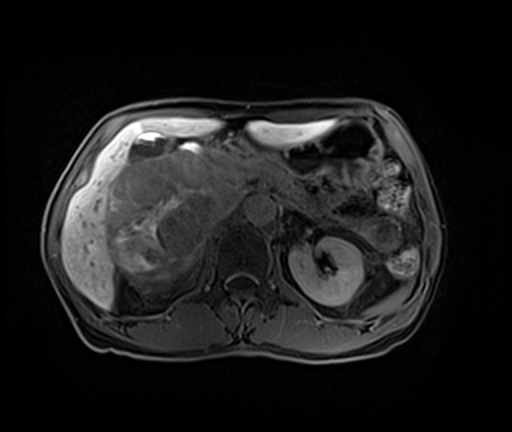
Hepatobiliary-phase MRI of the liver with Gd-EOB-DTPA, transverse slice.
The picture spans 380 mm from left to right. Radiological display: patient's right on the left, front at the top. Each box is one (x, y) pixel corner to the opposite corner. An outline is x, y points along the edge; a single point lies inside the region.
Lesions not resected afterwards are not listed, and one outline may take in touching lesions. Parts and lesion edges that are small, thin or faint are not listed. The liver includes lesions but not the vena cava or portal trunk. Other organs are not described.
{"liver": "(62, 116) to (223, 307) and (248, 118) to (339, 147)", "spleen": "outline 414,280 415,287 403,301 400,301 397,305 394,305 381,313 376,313 375,315 362,315 362,312 365,312 368,308 373,308 380,302 387,300 400,288 403,288 408,282 413,282", "right paraspinal musculature": "(130, 304) to (237, 347)", "left paraspinal musculature": "(246, 306) to (359, 351)", "focal liver lesion": "(106, 152) to (223, 279); longest diameter 104 mm here; hypointense to the surrounding liver"}